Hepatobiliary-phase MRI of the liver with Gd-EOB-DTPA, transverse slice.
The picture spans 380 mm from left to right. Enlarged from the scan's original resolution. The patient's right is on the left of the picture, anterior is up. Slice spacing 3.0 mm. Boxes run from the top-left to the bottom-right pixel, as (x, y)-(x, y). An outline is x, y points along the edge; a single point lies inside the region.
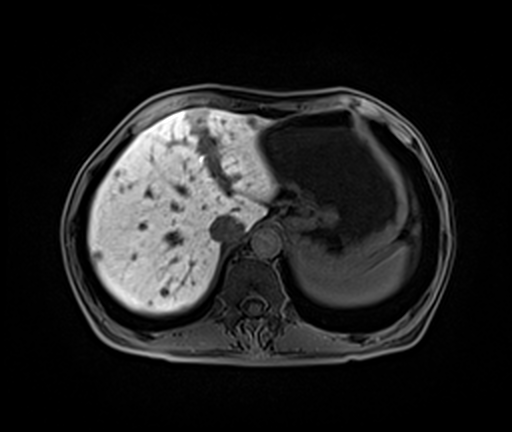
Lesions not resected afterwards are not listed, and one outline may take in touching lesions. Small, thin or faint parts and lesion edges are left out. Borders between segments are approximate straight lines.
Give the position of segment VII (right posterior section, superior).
Outline (206, 228) (209, 228) (214, 240) (221, 242) (211, 277) (201, 297) (177, 311) (142, 311) (116, 301) (90, 265) (90, 254) (96, 252).
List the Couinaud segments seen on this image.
Segments I, III, IV, VII and VIII.
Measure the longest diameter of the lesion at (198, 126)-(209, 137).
About 10 mm.
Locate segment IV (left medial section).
Outline (182, 110) (201, 110) (201, 137) (197, 136) (197, 151) (203, 158) (209, 179) (225, 192) (219, 215) (132, 145) (148, 128).
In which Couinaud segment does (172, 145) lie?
Segment IV (left medial section).